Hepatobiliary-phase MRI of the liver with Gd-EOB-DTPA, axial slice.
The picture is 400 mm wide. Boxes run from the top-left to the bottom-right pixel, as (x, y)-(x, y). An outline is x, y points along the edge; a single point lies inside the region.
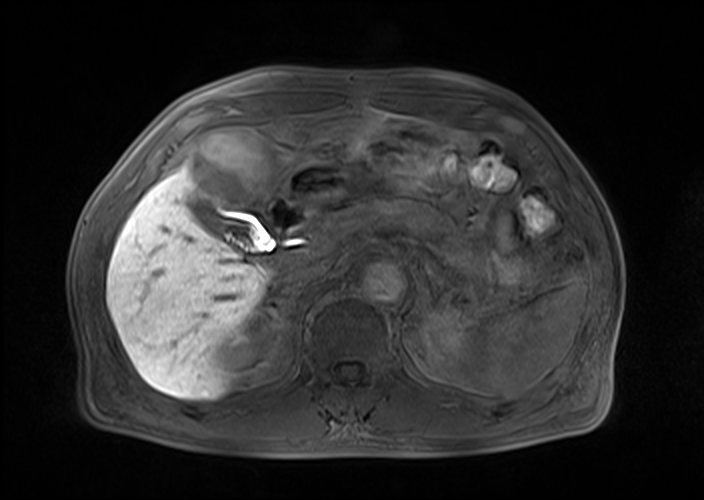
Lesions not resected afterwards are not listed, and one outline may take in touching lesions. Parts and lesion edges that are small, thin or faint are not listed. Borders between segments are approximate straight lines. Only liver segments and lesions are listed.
Segment IV (left medial section) lies at (231, 167). Segment V (right anterior section, inferior) is seen at (164, 263). Segment VI (right posterior section, inferior) is seen at (181, 354). The hepatic lesion lies at (188, 128)-(279, 207), in segment IV, longest diameter 53 mm here, darker than the surrounding parenchyma.